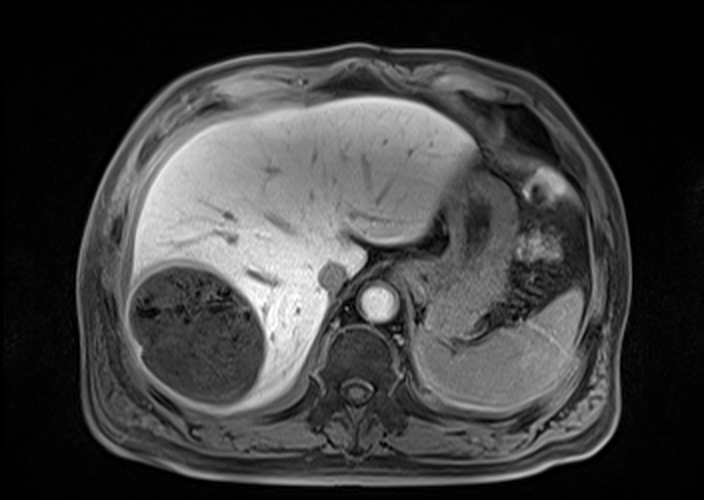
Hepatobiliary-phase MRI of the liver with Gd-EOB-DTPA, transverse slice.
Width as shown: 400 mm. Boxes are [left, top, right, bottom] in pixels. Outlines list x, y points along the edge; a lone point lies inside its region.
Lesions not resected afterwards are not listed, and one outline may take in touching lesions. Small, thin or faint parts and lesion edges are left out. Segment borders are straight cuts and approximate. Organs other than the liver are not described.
S1 lies at [326, 238, 367, 277]. S2 occupies [358, 98, 473, 243]. S4 is seen at outline 348,98 375,98 357,237 336,239 325,253 180,151 196,134 224,120 280,108 311,108. S7 is seen at [126, 282, 327, 415]. S8 is seen at outline 178,150 325,254 327,263 319,270 317,281 132,281 136,265 134,240 146,196 162,166. The lesion is seen at [126, 266, 269, 409], lying in S7, 91 mm across on this slice, hypointense relative to the liver.